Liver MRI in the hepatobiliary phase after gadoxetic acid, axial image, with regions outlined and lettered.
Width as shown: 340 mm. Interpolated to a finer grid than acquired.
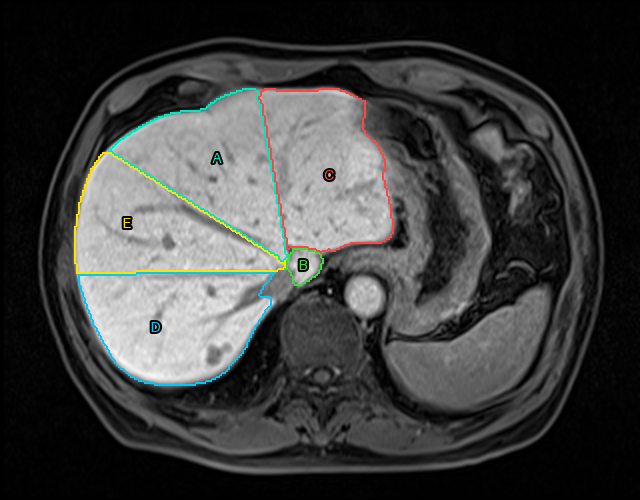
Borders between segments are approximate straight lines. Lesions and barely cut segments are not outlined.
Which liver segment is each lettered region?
A: segment IV
B: segment I
C: segment II
D: segment VII
E: segment VIII